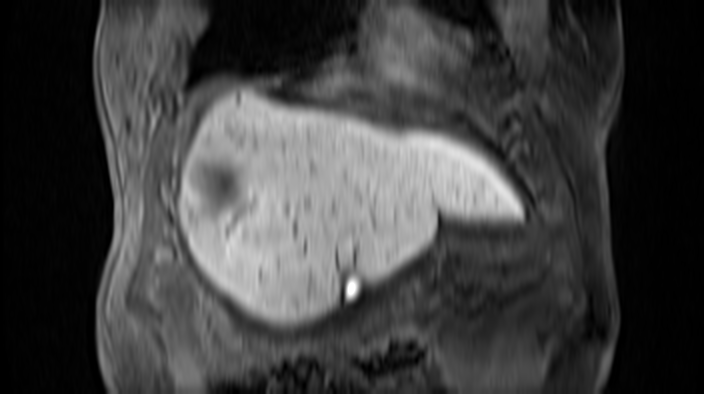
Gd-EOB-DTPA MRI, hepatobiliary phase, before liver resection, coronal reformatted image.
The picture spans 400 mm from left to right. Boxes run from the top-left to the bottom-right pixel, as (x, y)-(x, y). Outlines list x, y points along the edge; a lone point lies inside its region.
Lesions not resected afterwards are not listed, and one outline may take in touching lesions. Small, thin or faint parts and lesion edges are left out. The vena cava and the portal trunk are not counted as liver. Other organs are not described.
{"liver": "outline (235, 86) (252, 86) (261, 99) (293, 111) (313, 106) (331, 117) (360, 117) (371, 129) (436, 129) (474, 142) (513, 186) (525, 210) (523, 226) (455, 227) (439, 214) (435, 238) (406, 270) (384, 282) (361, 282) (351, 270) (341, 278) (335, 312) (314, 325) (290, 331) (259, 325) (198, 269) (176, 207) (190, 136) (212, 100)", "liver lesion": "outline (207, 166) (218, 166) (221, 172) (237, 173) (237, 183) (243, 198) (242, 208) (217, 208) (213, 214) (210, 208) (202, 207) (206, 198) (195, 196) (194, 192) (204, 189); 31 mm across on this slice; hypointense to the surrounding liver"}